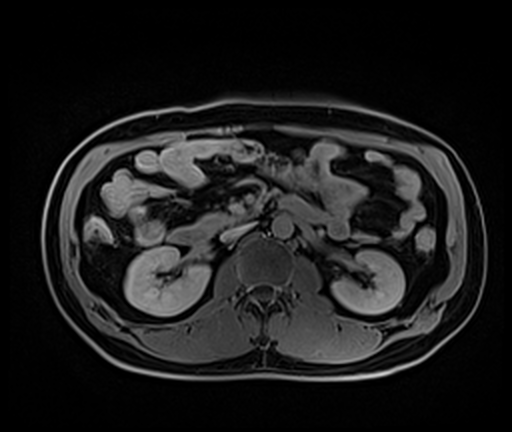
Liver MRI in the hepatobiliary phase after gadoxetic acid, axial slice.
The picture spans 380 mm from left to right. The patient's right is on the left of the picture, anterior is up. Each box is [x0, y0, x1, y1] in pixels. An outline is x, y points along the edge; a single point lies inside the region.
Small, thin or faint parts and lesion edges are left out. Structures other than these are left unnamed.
The right paraspinal muscle group (erector spinae) is seen at [146, 312, 261, 361]. The left paraspinal muscle group (erector spinae) lies at [268, 306, 383, 363].